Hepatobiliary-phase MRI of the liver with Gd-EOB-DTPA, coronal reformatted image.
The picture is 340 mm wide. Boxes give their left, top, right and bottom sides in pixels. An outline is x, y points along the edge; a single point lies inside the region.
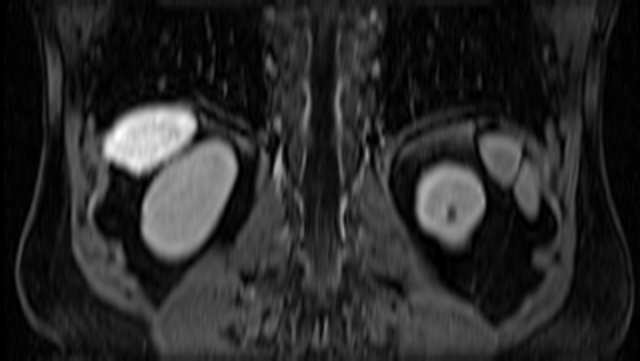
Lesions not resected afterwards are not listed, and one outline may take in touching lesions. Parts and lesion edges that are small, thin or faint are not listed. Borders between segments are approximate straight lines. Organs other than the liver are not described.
Located structures:
- S6: left=106, top=141, right=183, bottom=174
- S7: left=108, top=107, right=193, bottom=140
No lesion that was later resected is cut by this slice.